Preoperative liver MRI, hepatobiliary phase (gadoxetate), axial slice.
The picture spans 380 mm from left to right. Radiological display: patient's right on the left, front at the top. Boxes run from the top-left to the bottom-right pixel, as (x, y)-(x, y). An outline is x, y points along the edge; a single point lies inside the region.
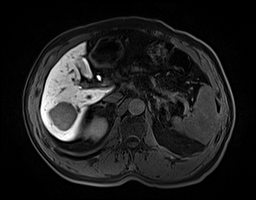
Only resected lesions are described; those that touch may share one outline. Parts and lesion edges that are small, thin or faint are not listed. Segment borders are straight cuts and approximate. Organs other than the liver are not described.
Segment 4: outline (82, 43) (84, 43) (85, 44) (85, 45) (84, 46) (84, 53) (83, 53) (81, 55) (79, 56) (77, 61) (75, 63) (66, 54) (66, 53) (68, 52) (71, 49) (74, 48) (76, 46) (77, 46). Segment 5: outline (65, 54) (75, 64) (75, 66) (79, 73) (79, 79) (77, 80) (76, 83) (81, 89) (106, 90) (111, 87) (112, 89) (105, 93) (100, 98) (91, 98) (80, 101) (57, 100) (50, 102) (42, 102) (45, 83) (49, 73). Segment 6: outline (91, 99) (98, 99) (86, 106) (79, 130) (73, 138) (68, 140) (60, 139) (54, 135) (45, 125) (41, 115) (42, 103) (50, 103) (57, 101) (80, 102). Hepatic lesion: outline (59, 102) (70, 103) (76, 112) (76, 119) (71, 125) (70, 128) (66, 131) (60, 130) (50, 116) (49, 111), in segment 6, measuring 46 mm on this slice, hypointense to the surrounding liver.